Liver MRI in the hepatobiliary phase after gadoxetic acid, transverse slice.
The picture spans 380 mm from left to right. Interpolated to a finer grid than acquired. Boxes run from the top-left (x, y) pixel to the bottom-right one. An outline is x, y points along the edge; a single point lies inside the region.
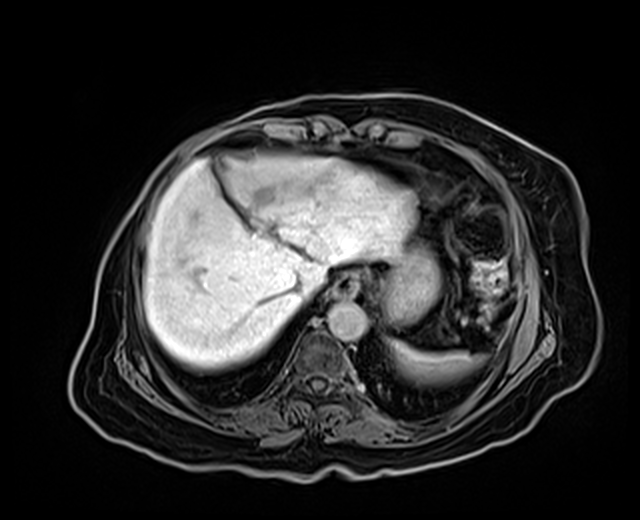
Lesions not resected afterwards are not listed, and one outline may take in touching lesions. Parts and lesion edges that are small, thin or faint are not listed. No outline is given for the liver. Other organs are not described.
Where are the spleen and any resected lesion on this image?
The spleen lies at outline 394,348 418,362 435,364 444,360 471,360 479,367 457,381 420,381 404,373 398,356 392,351.